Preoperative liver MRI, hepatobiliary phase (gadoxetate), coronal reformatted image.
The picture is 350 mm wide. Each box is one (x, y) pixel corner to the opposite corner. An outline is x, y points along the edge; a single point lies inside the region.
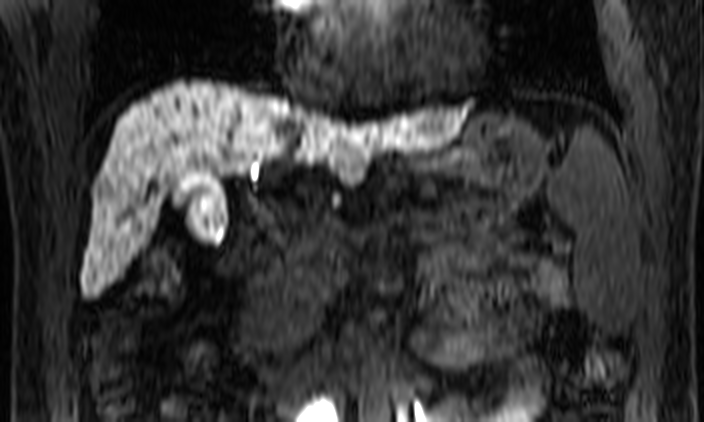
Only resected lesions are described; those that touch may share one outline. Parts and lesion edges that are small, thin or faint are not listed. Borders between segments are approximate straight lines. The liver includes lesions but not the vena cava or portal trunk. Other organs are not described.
The liver occupies outline 171,80 232,80 244,92 272,96 295,113 327,117 347,129 400,113 467,115 459,135 440,144 376,148 358,180 345,180 327,160 299,156 298,136 286,152 252,160 240,172 149,184 159,198 151,231 111,280 86,292 82,270 92,194 114,129 133,104. The spleen lies at outline 578,129 595,129 605,141 607,151 613,153 635,226 635,296 618,325 593,321 590,310 580,304 574,292 578,234 550,195 550,182 566,159 568,145.